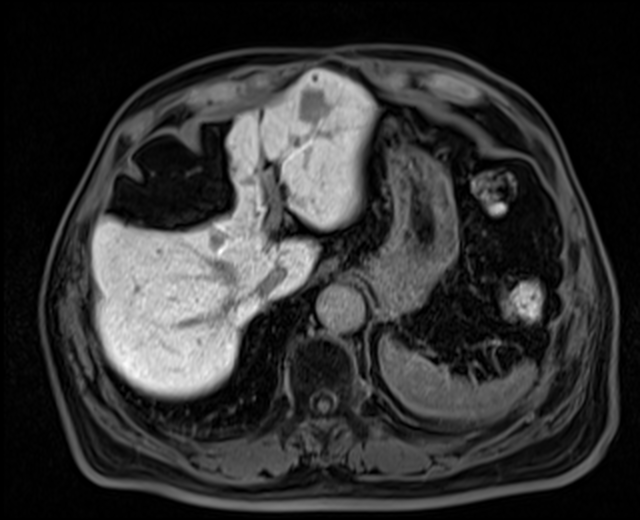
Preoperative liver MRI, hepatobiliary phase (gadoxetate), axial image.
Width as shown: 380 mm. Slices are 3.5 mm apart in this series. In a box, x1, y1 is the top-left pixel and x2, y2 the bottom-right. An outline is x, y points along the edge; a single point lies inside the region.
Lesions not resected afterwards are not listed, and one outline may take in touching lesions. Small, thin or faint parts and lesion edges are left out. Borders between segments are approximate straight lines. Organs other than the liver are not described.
Segment I (caudate lobe) is seen at outline 288,238 313,238 317,240 321,244 321,257 313,266 307,279 295,291 283,297 270,299 268,294 278,287 280,280 284,277 284,268 281,263 276,261 278,242. Segment III (left lateral section, inferior) lies at outline 308,70 333,70 357,80 375,102 379,118 365,160 365,207 355,221 333,231 310,225 286,207 284,190 280,185 280,164 270,161 260,147 262,108 285,94. Segment IV (left medial section): outline 260,106 259,147 263,155 257,173 265,204 261,225 275,250 275,263 271,271 256,283 172,232 207,228 234,211 234,184 230,177 226,136 242,112 248,108 257,110. Segment VII (right posterior section, superior) is seen at outline 258,292 261,305 239,332 231,373 211,391 193,395 158,395 134,385 108,359 108,354 114,350 255,296. Segment VIII (right anterior section, superior) lies at outline 106,218 115,218 128,228 142,232 173,234 245,276 248,282 257,286 257,293 108,353 96,321 100,290 90,259 96,226. Lesion: outline 304,86 323,90 325,101 333,106 331,113 327,117 322,117 315,125 298,119 298,100 300,90, located in segment III, longest diameter 24 mm here, darker than the surrounding parenchyma.